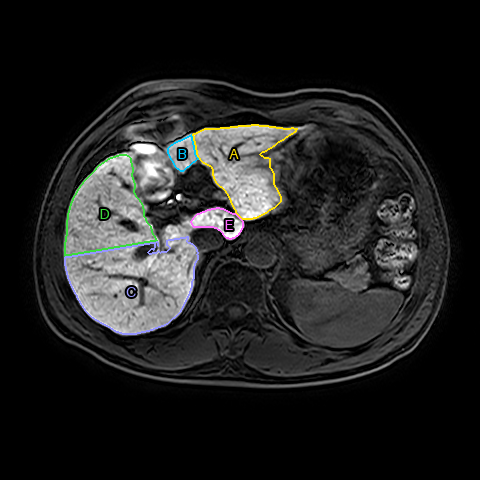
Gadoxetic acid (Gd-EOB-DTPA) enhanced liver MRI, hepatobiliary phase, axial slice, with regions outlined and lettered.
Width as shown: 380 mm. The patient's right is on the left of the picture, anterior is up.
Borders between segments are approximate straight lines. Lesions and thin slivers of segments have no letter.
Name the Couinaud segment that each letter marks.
A: segment III (left lateral section, inferior)
B: segment IV (left medial section)
C: segment VI (right posterior section, inferior)
D: segment V (right anterior section, inferior)
E: segment I (caudate lobe)